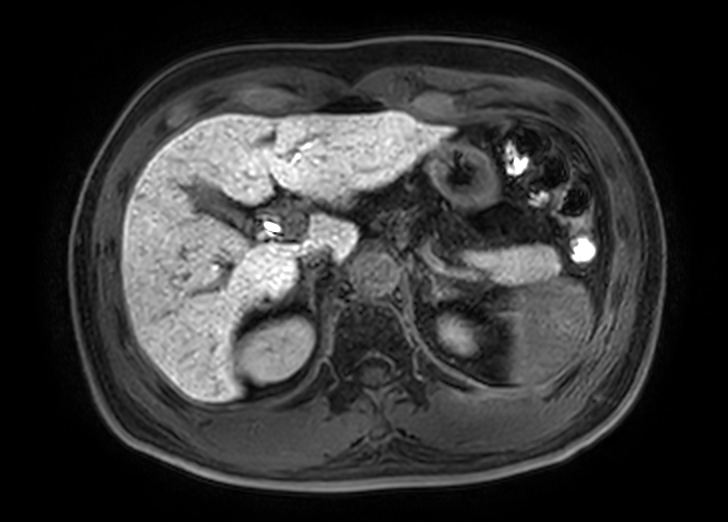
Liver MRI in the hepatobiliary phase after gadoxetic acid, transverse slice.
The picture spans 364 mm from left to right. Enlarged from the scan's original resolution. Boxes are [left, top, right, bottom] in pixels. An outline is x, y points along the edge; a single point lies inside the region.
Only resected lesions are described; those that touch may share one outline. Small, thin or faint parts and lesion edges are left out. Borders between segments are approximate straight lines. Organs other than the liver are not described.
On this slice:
- S1: outline 316,214 337,216 355,226 357,241 343,259 336,259 334,254 325,247 305,251 300,249 308,235 310,220
- S3: outline 378,112 401,112 420,124 447,128 447,133 391,179 373,187 354,189 337,199 302,193 276,179 268,122 312,114
- S4: outline 226,114 267,120 275,177 269,174 271,189 257,201 244,201 202,179 166,145 192,126
- S5: outline 164,146 201,178 192,179 185,186 198,214 221,222 252,246 293,246 293,261 124,277 122,234 126,208 138,178
- S6: outline 280,262 293,262 295,266 291,285 279,295 264,295 248,305 231,330 229,357 239,386 237,395 223,401 188,395 140,345 124,293 124,278
No resected lesion lies on this slice.